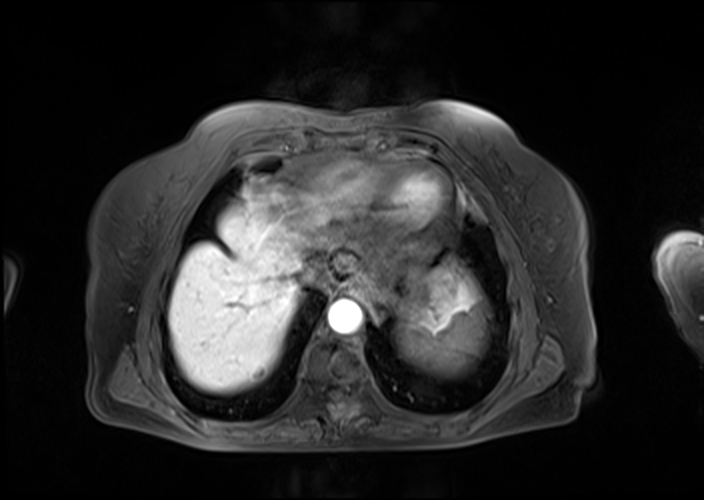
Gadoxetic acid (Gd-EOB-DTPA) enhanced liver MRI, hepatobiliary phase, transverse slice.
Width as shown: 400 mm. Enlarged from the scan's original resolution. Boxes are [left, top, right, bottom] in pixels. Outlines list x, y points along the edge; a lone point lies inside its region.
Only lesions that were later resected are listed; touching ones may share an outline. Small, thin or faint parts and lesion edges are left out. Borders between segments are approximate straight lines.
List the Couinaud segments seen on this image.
S4, S7 and S8.
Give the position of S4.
Outline 242,212 265,214 268,220 271,220 283,230 291,247 295,248 295,253 288,255 277,245 270,243 268,238 264,237 259,231 240,221 238,216 241,216.
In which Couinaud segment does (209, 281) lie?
S8.
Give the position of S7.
Outline 288,288 297,294 295,307 285,326 281,347 263,379 235,393 214,393 184,375 178,352 172,345 170,328.